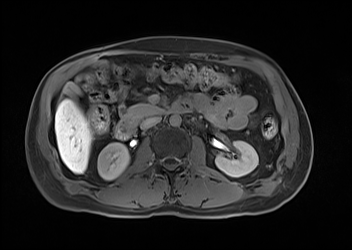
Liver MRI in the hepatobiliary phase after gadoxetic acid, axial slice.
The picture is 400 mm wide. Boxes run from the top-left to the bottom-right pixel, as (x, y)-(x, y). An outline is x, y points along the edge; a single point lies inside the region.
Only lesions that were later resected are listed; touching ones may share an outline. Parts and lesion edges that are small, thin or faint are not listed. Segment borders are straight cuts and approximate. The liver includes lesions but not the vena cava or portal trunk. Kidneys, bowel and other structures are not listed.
{"liver": "(55, 98)-(92, 173)", "right paraspinal muscle group (erector spinae)": "(98, 179)-(167, 206)", "left paraspinal muscle group (erector spinae)": "(176, 175)-(242, 207)"}